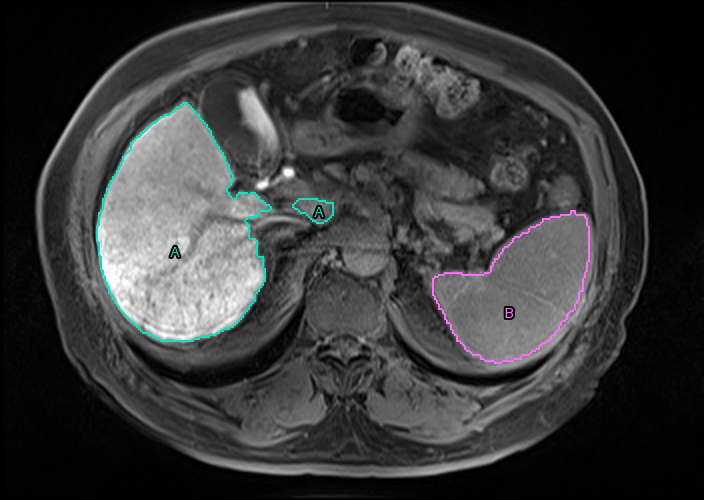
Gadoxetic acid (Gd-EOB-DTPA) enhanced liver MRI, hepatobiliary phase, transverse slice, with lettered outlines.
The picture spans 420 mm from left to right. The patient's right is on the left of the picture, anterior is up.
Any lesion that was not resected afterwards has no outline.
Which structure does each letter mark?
A: liver
B: spleen